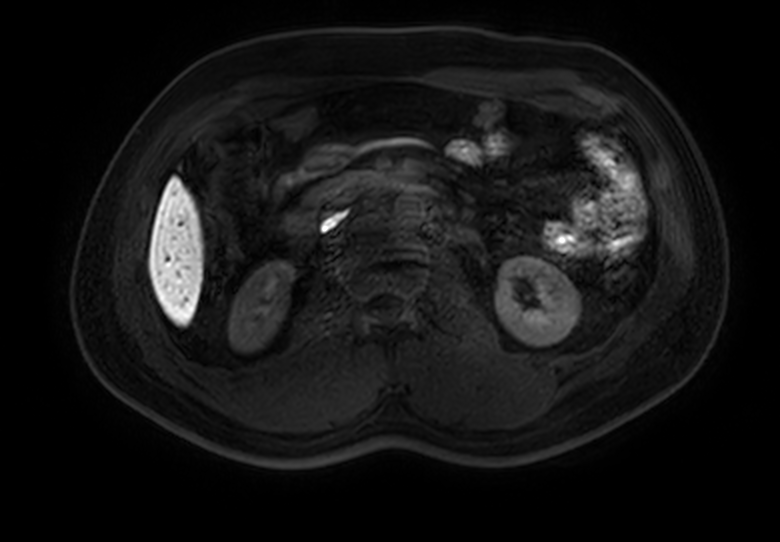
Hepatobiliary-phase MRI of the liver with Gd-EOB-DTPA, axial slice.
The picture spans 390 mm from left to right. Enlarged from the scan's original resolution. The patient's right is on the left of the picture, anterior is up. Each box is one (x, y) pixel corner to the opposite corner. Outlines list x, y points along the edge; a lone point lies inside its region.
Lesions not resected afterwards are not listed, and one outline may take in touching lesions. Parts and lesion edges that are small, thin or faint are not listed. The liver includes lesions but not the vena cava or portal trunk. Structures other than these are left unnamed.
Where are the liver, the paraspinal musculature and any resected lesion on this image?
The liver is seen at outline 170,176 179,176 187,184 199,206 203,275 199,299 187,327 178,327 168,319 150,281 150,228. The right paraspinal musculature is seen at outline 330,330 351,332 354,348 364,342 379,342 387,354 385,385 377,390 377,399 355,417 313,431 264,431 242,423 224,407 220,401 222,388 285,366 299,358 312,340. The left paraspinal musculature is seen at outline 430,326 494,358 547,374 553,380 551,397 527,421 518,421 511,427 452,425 432,417 412,397 404,371 408,350 424,341.